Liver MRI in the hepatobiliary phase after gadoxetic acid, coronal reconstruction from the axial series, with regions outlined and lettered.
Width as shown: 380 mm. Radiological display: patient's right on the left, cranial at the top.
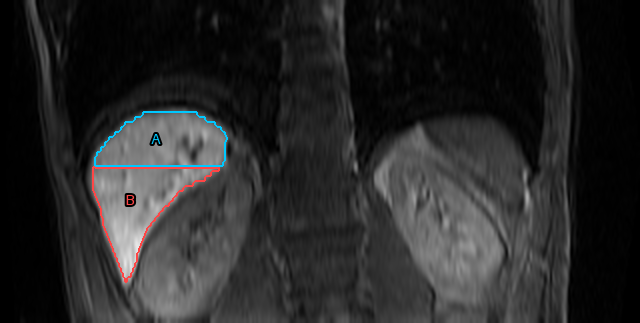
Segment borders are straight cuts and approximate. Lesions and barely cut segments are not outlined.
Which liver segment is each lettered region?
A: S7
B: S6